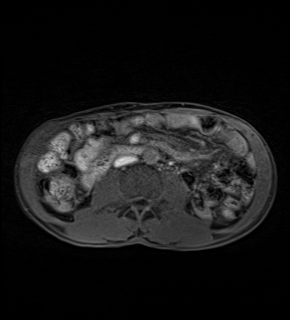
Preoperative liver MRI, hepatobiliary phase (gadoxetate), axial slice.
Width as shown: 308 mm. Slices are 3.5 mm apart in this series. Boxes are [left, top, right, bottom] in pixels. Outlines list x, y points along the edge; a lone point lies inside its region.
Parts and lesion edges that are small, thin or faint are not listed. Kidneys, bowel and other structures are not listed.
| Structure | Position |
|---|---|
| right back muscle group (paraspinal) | outline 106,213 114,213 118,219 123,217 134,220 135,228 132,233 123,239 105,238 101,240 89,240 75,238 66,231 66,228 70,224 92,219 |
| left back muscle group (paraspinal) | (171, 229) |